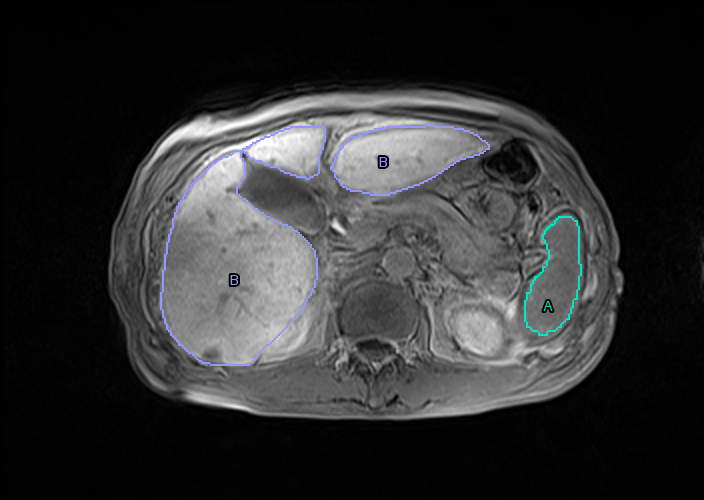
Liver MRI in the hepatobiliary phase after gadoxetic acid, axial image, with regions outlined and lettered.
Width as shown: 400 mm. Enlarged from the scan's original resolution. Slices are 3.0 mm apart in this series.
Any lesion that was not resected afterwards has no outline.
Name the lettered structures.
A: spleen
B: liver